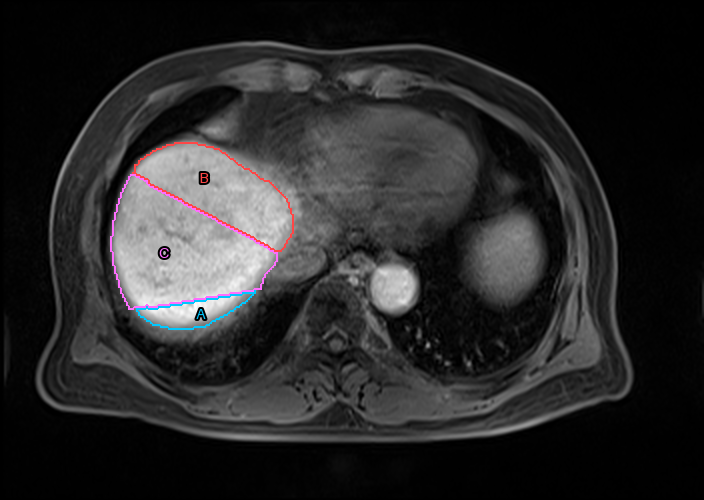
Preoperative liver MRI, hepatobiliary phase (gadoxetate), transverse slice, with lettered outlines.
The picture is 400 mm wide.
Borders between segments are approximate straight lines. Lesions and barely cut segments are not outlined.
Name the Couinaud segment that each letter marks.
A: segment VII
B: segment IV
C: segment VIII